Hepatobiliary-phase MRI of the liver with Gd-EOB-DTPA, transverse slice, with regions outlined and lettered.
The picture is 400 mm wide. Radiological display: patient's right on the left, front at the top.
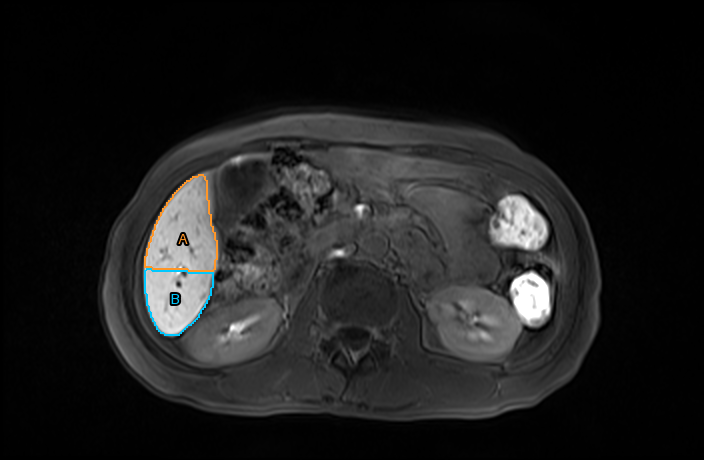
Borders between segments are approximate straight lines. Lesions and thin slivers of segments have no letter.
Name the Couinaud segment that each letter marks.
A: Couinaud segment V
B: Couinaud segment VI